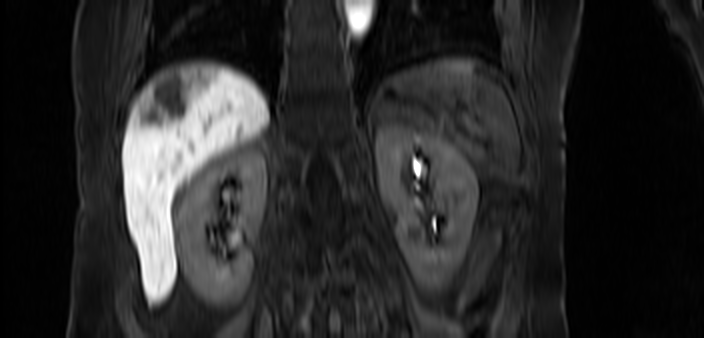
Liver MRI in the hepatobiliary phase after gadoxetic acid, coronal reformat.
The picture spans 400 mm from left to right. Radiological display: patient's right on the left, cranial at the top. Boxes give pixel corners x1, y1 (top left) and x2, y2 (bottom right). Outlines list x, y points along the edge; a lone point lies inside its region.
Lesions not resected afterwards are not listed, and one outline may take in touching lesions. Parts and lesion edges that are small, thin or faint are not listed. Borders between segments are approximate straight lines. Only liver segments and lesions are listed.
Segment 5: outline 125,132 141,132 143,138 141,162 137,170 139,188 131,191 131,231 126,215 122,178 122,143. Segment 6 occupies outline 142,132 259,132 246,142 232,142 175,186 171,230 177,278 167,291 167,299 158,305 149,305 144,294 140,249 132,236 132,191 140,188. Segment 7: outline 205,63 226,63 229,69 249,75 267,107 269,120 263,130 146,131 146,122 150,120 146,101 176,100 179,95 192,90 195,84 205,84. Segment 8 is seen at outline 179,63 202,63 205,83 195,83 176,99 147,99 145,131 126,131 130,107 138,104 134,96 142,93 159,69 176,69. The hepatic lesion lies at x1=142 y1=74 x2=185 y2=120, in segments 7 and 8, measuring 34 mm on this slice, hypointense to the surrounding liver.